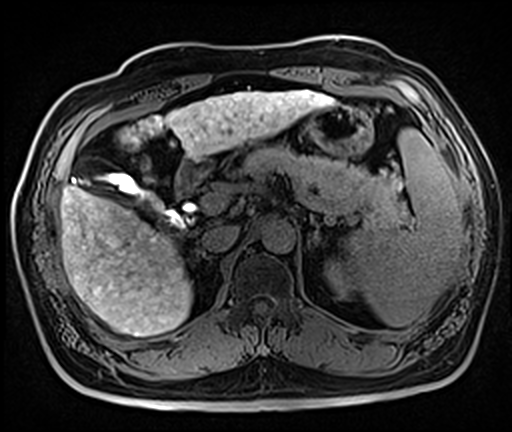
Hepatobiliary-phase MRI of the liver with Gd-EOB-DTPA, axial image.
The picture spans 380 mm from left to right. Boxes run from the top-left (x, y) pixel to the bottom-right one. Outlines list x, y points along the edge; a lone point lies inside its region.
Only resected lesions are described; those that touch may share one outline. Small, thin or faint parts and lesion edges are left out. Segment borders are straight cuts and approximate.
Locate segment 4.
(155, 124).
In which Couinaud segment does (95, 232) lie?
Segment 5.
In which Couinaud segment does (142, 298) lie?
Segment 6.
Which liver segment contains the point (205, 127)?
Segment 3.
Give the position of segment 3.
(166, 90) to (331, 157).
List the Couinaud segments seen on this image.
Segments 3, 4, 5 and 6.